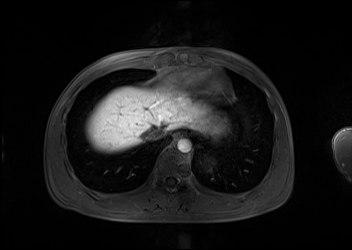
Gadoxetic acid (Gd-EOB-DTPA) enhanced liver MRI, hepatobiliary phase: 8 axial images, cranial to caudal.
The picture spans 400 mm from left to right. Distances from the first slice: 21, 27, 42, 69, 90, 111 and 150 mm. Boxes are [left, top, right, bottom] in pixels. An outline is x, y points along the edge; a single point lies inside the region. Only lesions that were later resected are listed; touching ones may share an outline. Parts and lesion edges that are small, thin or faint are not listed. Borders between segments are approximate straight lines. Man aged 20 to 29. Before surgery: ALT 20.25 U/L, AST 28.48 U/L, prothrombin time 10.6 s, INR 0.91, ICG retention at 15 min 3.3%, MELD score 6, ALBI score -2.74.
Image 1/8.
Seen here: segments 2, 4, 7 and 8.
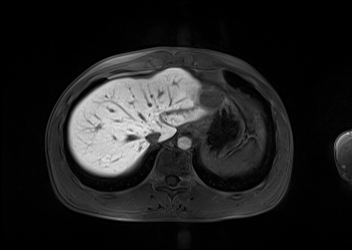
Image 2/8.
Seen here: segments 1, 2, 4, 7 and 8. Focal liver lesion at [197, 84, 224, 109], located in segment 2, measuring 34 mm on this slice, hypointense to the surrounding liver.
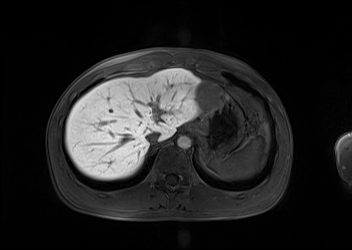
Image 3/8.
Seen here: segments 1, 2, 4, 7 and 8. Focal liver lesion at [194, 80, 223, 111], in segment 2, measuring 37 mm on this slice, darker than the surrounding parenchyma.
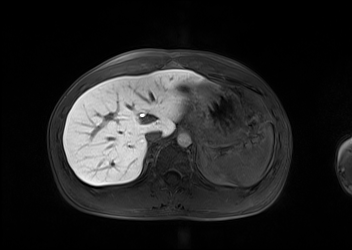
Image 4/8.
Seen here: segments 1, 3, 4, 7 and 8. Focal liver lesion at [195, 83, 214, 98], located in segment 3, longest diameter 24 mm here, hypointense relative to the liver.
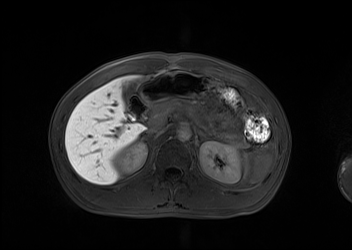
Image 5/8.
Seen here: segments 4, 5 and 6.
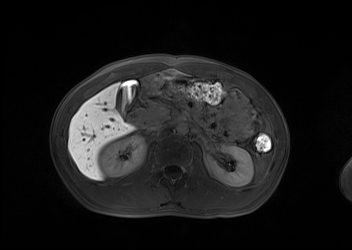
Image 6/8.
Seen here: segments 4, 5 and 6.
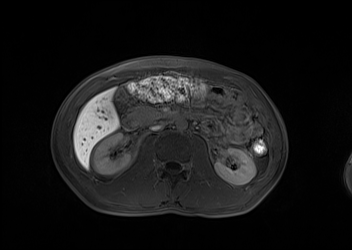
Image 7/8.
Seen here: segments 4, 5 and 6.
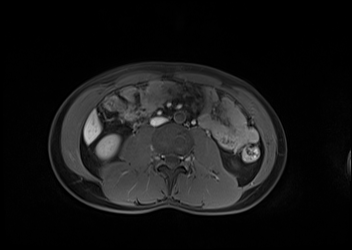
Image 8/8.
Seen here: the liver.
Overall: focal liver lesion in segment 2, extending into segment 3, up to 37 mm across; later resected. Histology of the resected specimen: hepatocellular carcinoma.
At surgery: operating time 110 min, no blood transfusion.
No post-hepatectomy liver failure of grade B or C was recorded.